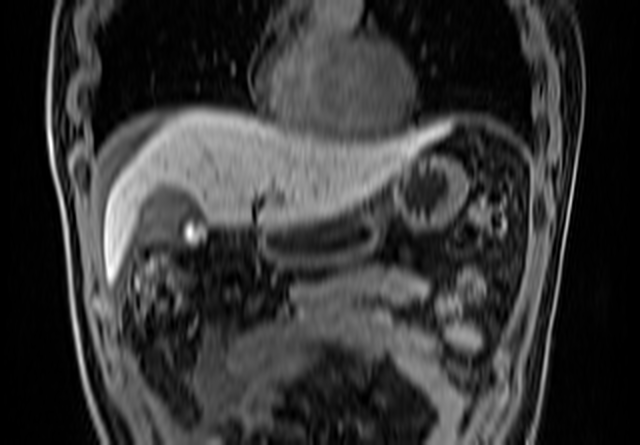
Preoperative liver MRI, hepatobiliary phase (gadoxetate), coronal reconstruction from the axial series.
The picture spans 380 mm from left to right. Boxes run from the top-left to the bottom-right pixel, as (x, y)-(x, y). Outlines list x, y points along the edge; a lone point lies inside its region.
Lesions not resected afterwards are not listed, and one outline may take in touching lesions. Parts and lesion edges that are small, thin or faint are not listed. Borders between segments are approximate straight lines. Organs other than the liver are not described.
{"segment 2": "outline (435, 121) (451, 122) (445, 135) (420, 146) (410, 161) (374, 191) (278, 191) (294, 160) (296, 137) (319, 137) (321, 142) (388, 142) (390, 137) (406, 137) (409, 131) (421, 131) (423, 126) (433, 126)", "segment 3": "(258, 192)-(369, 227)", "segment 4": "(142, 111)-(295, 227)", "segment 5": "(104, 202)-(139, 277)", "segment 8": "(110, 152)-(147, 202)"}